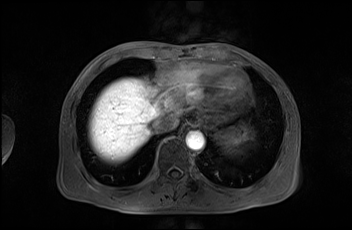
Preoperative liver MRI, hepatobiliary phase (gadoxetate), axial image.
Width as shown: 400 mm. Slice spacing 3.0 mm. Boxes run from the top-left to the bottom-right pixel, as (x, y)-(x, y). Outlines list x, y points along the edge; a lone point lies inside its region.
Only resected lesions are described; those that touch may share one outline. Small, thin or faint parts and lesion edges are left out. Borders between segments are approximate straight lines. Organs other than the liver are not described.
Segment IV: (152, 100). Segment VII is seen at (117, 150). Segment VIII: (120, 110).